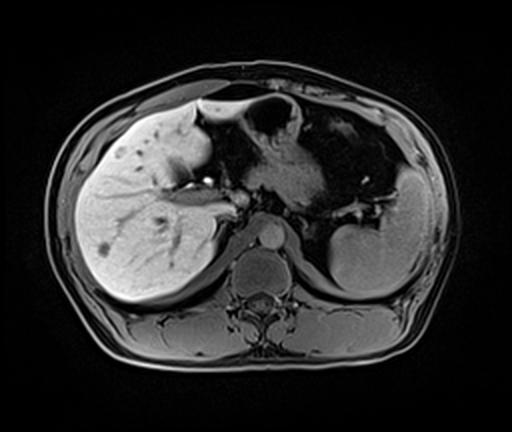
Preoperative liver MRI, hepatobiliary phase (gadoxetate), transverse slice.
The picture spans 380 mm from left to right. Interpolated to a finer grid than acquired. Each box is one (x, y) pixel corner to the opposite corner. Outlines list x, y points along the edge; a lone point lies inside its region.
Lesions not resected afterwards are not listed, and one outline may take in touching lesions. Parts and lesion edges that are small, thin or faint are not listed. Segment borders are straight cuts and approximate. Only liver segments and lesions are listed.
S1 lies at outline 236,196 245,196 245,201 243,203 238,203 233,211 226,211 225,213 216,213 214,211 214,204 221,204 222,202 229,204 234,201. S3: outline 198,100 249,100 249,105 231,117 214,119 200,111 196,105. S4 lies at outline 190,102 195,102 197,106 193,125 207,140 205,157 195,165 170,163 159,153 126,133 138,120 146,116 173,110. S5 occupies outline 124,134 169,162 171,185 163,190 164,200 176,206 213,206 215,217 150,219 127,223 76,223 76,204 82,186 110,146. S6 occupies outline 182,218 215,218 215,229 211,234 211,259 181,287 135,301 112,295 94,277 84,259 76,231 76,224 127,224. Liver lesion 1: (98, 242) to (109, 257), in S6, longest diameter 12 mm here, hypointense relative to the liver. Liver lesion 2 lies at (114, 146) to (125, 157), located in S5, 11 mm across on this slice.